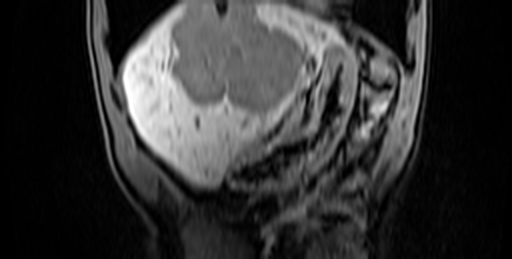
Hepatobiliary-phase MRI of the liver with Gd-EOB-DTPA, coronal reformat.
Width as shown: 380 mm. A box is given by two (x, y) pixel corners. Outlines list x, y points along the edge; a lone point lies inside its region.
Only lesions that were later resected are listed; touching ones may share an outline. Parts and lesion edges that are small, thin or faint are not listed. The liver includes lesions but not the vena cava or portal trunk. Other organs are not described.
Liver: (124, 0)-(339, 185). The spleen is seen at (370, 61)-(397, 79). The liver lesion occupies (170, 0)-(305, 112), longest diameter 106 mm here, darker than the surrounding parenchyma.